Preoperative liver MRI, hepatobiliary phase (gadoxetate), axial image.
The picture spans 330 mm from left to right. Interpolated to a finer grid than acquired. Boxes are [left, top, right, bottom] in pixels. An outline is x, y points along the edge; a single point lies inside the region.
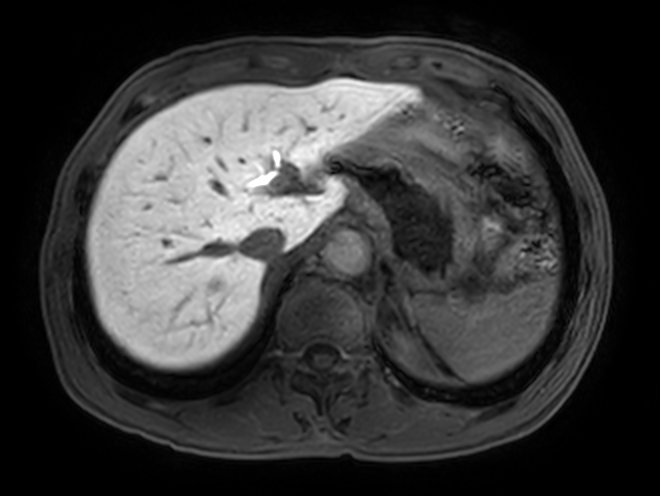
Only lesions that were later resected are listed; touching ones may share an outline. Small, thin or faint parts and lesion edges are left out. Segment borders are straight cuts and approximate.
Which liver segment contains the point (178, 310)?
Segment VII.
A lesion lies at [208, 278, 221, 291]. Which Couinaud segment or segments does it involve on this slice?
Segment VII.
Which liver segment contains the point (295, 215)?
Segment I.
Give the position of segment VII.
Outline 220,246 235,246 263,266 253,319 231,347 199,365 160,367 132,355 110,335 96,309 90,264.
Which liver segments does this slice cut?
Segments I, II, IV, VII and VIII.
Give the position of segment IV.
Outline 242,84 265,174 263,187 269,194 259,215 138,129 152,116 190,96.